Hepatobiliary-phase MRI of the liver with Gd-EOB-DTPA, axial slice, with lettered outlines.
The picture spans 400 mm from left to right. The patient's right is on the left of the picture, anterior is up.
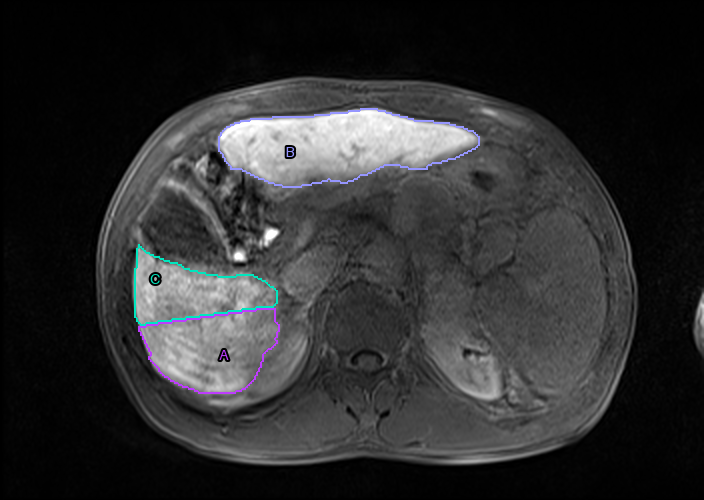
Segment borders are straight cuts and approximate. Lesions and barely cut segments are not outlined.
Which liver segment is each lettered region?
A: segment 6
B: segment 3
C: segment 5